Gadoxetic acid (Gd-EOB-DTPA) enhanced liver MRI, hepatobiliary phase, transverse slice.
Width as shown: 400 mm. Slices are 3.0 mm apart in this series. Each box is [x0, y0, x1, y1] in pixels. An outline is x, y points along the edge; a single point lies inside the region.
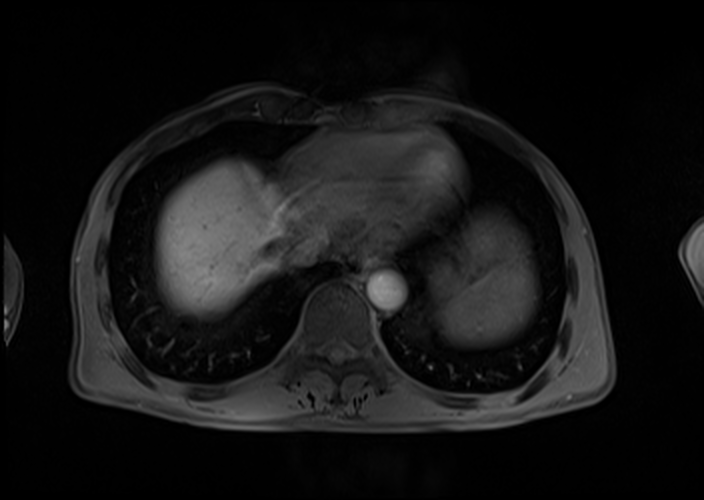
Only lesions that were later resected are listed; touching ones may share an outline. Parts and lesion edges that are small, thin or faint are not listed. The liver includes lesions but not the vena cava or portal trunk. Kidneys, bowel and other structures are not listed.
The liver is seen at [158, 162, 287, 313]. The spleen lies at [446, 274, 531, 335].
No resected lesion lies on this slice.